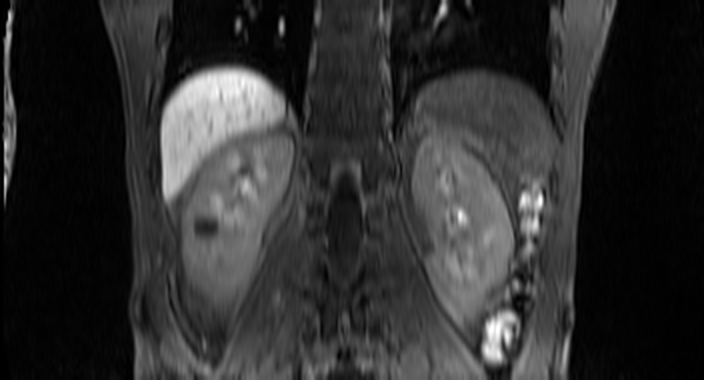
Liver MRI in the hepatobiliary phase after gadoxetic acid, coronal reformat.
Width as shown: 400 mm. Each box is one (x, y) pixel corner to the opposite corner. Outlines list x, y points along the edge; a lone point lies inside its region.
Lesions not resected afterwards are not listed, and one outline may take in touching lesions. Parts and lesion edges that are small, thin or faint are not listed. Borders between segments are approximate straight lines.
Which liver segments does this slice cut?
Segments 6 and 7.
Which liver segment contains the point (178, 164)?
Segment 6.
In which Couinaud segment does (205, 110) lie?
Segment 7.